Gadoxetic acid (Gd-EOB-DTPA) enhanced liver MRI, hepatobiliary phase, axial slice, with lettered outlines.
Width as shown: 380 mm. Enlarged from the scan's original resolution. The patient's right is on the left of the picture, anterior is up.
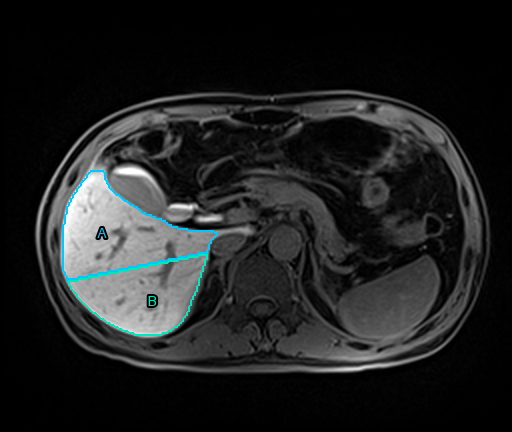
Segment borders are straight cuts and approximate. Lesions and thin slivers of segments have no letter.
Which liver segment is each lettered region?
A: S5
B: S6